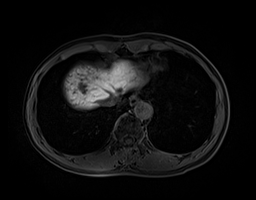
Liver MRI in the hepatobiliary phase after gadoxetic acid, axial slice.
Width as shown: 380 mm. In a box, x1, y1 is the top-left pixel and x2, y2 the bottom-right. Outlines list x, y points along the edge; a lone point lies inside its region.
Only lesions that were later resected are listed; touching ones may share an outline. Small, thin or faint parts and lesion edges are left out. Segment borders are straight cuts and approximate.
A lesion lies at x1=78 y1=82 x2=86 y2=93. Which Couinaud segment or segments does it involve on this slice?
S8.
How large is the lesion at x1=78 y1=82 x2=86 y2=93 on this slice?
About 19 mm.
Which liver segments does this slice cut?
S2, S4, S7 and S8.
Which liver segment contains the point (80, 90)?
S8.
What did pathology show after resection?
Hepatic metastasis.